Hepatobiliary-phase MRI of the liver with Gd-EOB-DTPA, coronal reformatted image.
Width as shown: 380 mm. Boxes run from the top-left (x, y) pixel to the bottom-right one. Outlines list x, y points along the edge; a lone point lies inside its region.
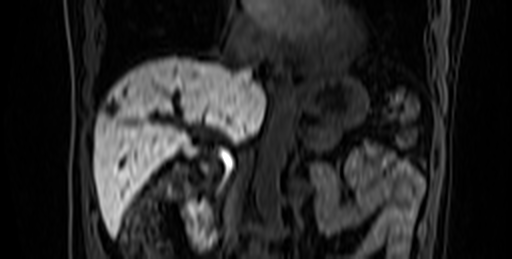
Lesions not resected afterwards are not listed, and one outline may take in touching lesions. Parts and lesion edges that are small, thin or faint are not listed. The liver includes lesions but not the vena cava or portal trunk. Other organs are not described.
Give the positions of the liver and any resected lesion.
The liver occupies outline 156,57 193,57 195,61 221,65 233,77 242,69 251,69 251,79 265,94 263,120 256,133 244,141 235,141 218,124 169,116 169,124 185,134 187,144 180,145 151,171 127,203 117,233 111,234 102,217 94,176 98,110 110,90 127,73 136,65 154,61. The hepatic lesion is seen at outline 107,97 116,97 119,102 119,112 113,120 108,120 102,112 98,112 99,109 104,108, longest diameter 18 mm here, darker than the surrounding parenchyma.